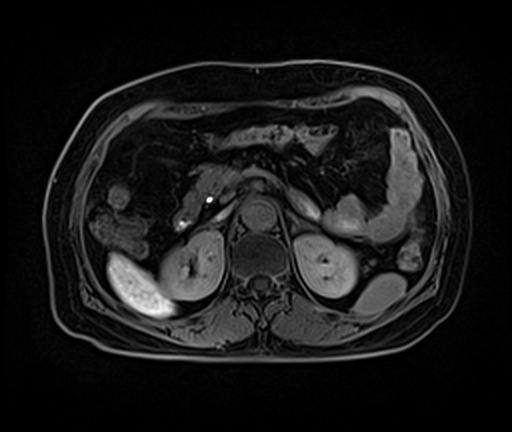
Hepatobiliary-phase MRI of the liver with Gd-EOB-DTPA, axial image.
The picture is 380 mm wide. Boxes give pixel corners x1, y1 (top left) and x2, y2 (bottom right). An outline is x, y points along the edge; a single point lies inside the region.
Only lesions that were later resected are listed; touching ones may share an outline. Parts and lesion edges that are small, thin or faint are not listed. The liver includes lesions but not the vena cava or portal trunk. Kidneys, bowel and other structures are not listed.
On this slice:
- Liver: outline 112,256 125,258 140,272 149,276 159,293 171,302 173,311 167,315 150,315 126,303 116,291 108,271
- Spleen: x1=354 y1=272 x2=405 y2=315
- Right paraspinal muscle group: x1=172 y1=300 x2=255 y2=345
- Left paraspinal muscle group: outline 296,300 330,322 359,329 335,341 302,341 286,337 272,327 278,314 270,313 268,317 266,310 272,304 281,304 289,312
No resected lesion lies on this slice.